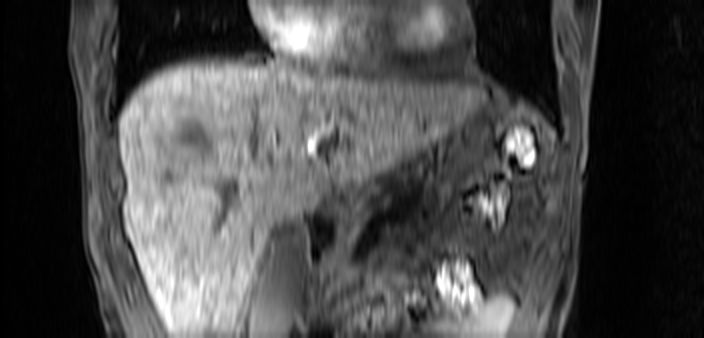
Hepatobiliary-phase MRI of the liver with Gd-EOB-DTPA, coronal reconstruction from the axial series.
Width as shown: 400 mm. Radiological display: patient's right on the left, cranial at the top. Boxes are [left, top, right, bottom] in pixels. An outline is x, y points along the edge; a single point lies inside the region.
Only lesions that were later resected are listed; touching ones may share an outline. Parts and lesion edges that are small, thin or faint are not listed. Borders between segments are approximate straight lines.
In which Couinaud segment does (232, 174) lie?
Segment VIII.
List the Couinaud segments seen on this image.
Segments II, III, IV, V, VI, VII and VIII.
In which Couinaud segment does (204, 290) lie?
Segment V.